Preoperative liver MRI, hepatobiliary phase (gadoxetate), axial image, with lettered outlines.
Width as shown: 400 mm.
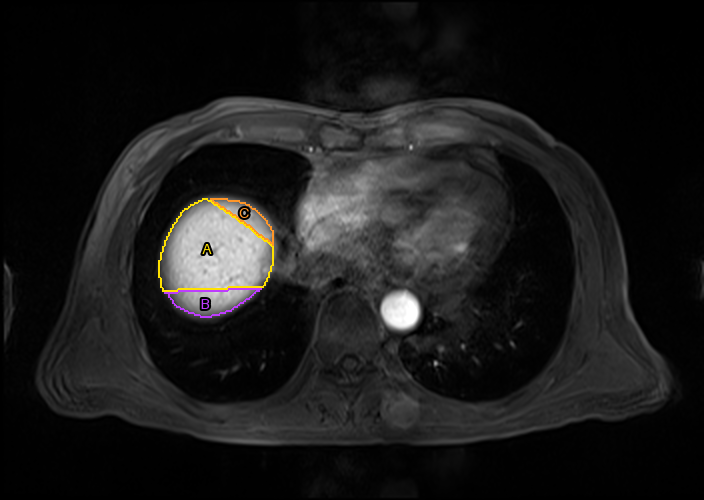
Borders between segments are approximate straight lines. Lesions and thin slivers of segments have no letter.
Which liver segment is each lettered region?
A: segment VIII
B: segment VII
C: segment IV